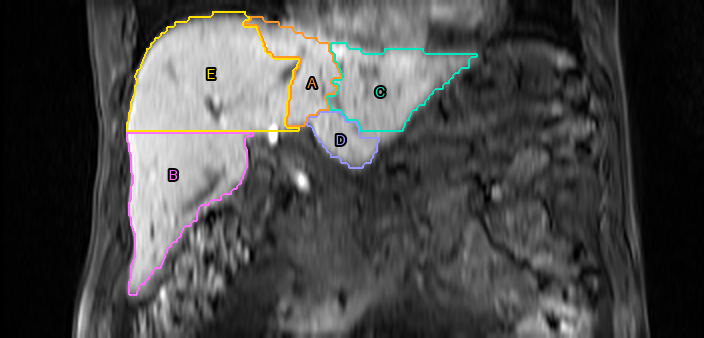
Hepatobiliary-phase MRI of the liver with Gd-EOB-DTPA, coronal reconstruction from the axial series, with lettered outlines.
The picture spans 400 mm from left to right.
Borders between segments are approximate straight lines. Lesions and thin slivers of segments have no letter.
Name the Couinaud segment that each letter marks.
A: S4
B: S5
C: S2
D: S1
E: S8